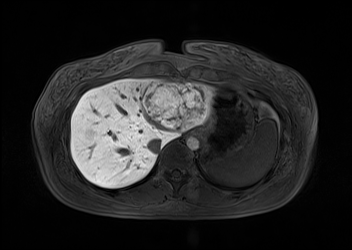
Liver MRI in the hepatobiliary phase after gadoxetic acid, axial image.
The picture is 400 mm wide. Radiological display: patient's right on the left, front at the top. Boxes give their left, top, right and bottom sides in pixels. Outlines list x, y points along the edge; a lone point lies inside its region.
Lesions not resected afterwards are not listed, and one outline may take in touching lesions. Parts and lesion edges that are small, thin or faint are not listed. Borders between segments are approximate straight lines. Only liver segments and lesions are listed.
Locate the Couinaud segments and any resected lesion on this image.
S1: outline (155, 127) (157, 129) (160, 129) (161, 130) (173, 131) (177, 133) (180, 133) (180, 135) (177, 137) (175, 137) (173, 139) (171, 139) (162, 147) (161, 147) (161, 139) (153, 138) (151, 134) (151, 130). S2 lies at outline (154, 79) (162, 79) (171, 83) (196, 82) (214, 87) (215, 91) (212, 96) (210, 114) (204, 123) (184, 132) (177, 132) (162, 127) (156, 83). S4: outline (119, 79) (154, 80) (160, 126) (155, 126) (150, 129) (104, 85). S7 is seen at outline (144, 146) (146, 146) (153, 154) (156, 154) (155, 161) (150, 170) (143, 177) (118, 187) (101, 187) (95, 184) (82, 174) (74, 161) (74, 159) (84, 158) (86, 156). S8: outline (102, 85) (105, 86) (150, 130) (152, 139) (143, 146) (91, 154) (73, 159) (70, 148) (72, 114) (79, 100) (87, 91). Liver lesion: outline (163, 83) (179, 83) (182, 85) (186, 83) (195, 83) (205, 86) (211, 96) (211, 109) (207, 119) (194, 128) (183, 130) (169, 128) (151, 118) (143, 105) (143, 97) (149, 88), located in S2, extending into S4, 80 mm across on this slice.